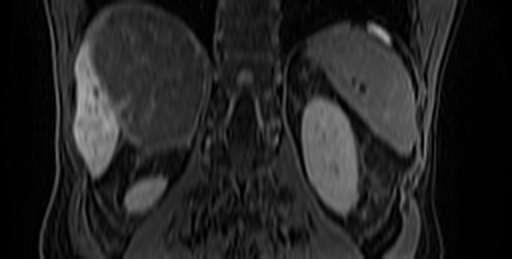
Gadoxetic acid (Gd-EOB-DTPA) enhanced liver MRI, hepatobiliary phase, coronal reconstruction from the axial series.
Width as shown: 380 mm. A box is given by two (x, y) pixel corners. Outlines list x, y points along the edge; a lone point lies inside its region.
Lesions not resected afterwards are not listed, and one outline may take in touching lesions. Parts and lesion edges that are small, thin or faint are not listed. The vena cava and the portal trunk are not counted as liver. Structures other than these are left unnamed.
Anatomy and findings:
- Liver: outline (122, 0) (139, 0) (183, 21) (207, 57) (207, 99) (201, 102) (203, 108) (188, 141) (174, 141) (168, 149) (135, 149) (131, 141) (118, 137) (109, 164) (94, 176) (72, 132) (78, 116) (74, 82) (80, 79) (74, 65) (80, 41) (88, 39) (88, 21) (97, 20) (109, 4) and outline (369, 24) (382, 24) (383, 27) (387, 29) (387, 39) (389, 43) (387, 44) (384, 39) (378, 39) (378, 33) (376, 31) (368, 31)
- Spleen: outline (337, 24) (346, 24) (348, 32) (362, 28) (403, 61) (411, 82) (417, 130) (410, 153) (393, 149) (392, 142) (332, 83) (330, 69) (334, 65) (323, 60) (322, 53) (342, 51) (328, 35) (328, 29)
- Hepatic lesion: outline (122, 0) (139, 0) (178, 16) (207, 65) (209, 79) (188, 141) (139, 149) (122, 136) (116, 110) (106, 99) (108, 82) (92, 71) (88, 43) (100, 13); longest diameter 118 mm here; hypointense relative to the liver